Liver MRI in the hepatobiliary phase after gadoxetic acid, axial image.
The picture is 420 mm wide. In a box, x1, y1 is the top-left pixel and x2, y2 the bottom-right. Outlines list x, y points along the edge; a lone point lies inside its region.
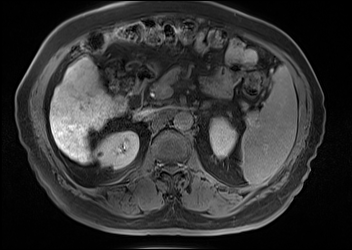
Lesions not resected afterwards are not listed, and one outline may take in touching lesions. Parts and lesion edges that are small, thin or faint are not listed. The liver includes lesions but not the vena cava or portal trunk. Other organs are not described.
Located structures:
- Liver: x1=50 y1=58 x2=111 y2=163
- Spleen: x1=242 y1=68 x2=296 y2=181
- Right back muscle group (paraspinal): x1=107 y1=179 x2=167 y2=213
- Left back muscle group (paraspinal): x1=178 y1=178 x2=242 y2=214
No lesion that was later resected is cut by this slice.